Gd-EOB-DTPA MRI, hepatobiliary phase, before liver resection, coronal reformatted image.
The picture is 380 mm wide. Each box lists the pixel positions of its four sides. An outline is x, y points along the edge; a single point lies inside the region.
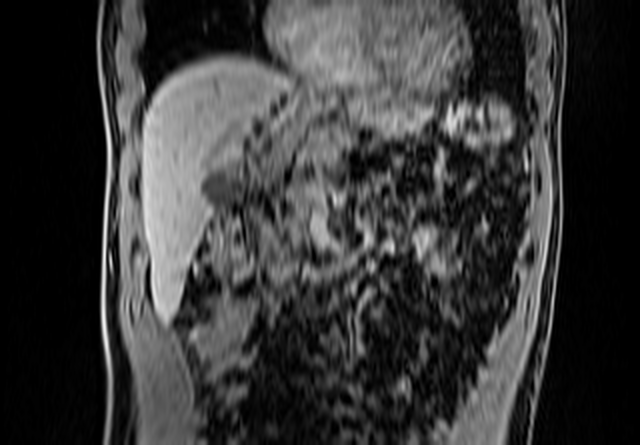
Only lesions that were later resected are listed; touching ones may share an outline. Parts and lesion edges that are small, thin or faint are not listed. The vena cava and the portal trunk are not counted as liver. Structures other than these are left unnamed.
The liver is seen at outline (200, 56) (255, 56) (263, 66) (272, 66) (288, 76) (293, 84) (265, 107) (263, 120) (251, 122) (251, 135) (245, 137) (241, 160) (215, 166) (199, 178) (201, 195) (213, 208) (213, 216) (201, 228) (199, 241) (191, 244) (183, 297) (177, 299) (177, 312) (163, 323) (154, 307) (152, 259) (142, 211) (142, 117) (160, 82).